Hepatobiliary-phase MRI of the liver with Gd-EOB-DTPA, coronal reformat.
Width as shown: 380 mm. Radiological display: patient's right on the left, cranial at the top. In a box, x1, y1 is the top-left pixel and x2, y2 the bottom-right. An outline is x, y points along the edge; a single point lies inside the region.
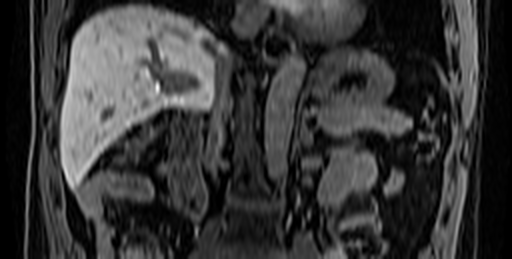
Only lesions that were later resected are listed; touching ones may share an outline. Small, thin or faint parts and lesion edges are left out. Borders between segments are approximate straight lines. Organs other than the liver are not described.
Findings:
- Segment V (right anterior section, inferior): outline 70,77 157,77 161,93 186,93 189,89 200,87 200,77 213,77 213,91 207,108 159,108 145,120 135,120 97,154 79,184 72,189 66,180 60,152 62,106
- Segment VIII (right anterior section, superior): outline 115,4 152,4 155,8 166,8 176,16 186,16 192,24 204,28 209,47 215,53 213,76 191,76 188,72 165,72 162,76 70,76 72,41 78,29 85,20
This slice passes through no resected lesion.